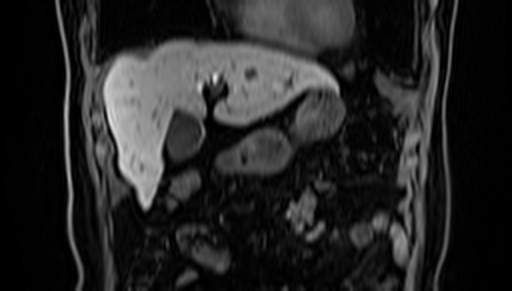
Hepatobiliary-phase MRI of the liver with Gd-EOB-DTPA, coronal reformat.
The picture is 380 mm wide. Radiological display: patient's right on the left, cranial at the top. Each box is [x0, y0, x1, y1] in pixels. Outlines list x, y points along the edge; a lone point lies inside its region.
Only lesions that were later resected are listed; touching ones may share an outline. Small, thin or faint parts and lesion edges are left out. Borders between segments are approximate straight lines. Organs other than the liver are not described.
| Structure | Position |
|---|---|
| segment II (left lateral section, superior) | outline 231,44 260,44 263,49 279,49 281,53 291,53 293,57 307,57 309,61 321,65 333,77 333,83 229,84 224,77 234,67 |
| segment III (left lateral section, inferior) | outline 230,85 313,85 313,87 303,88 286,104 277,108 274,112 267,112 265,116 259,116 257,120 247,120 245,124 230,124 228,120 220,120 216,116 216,106 230,95 |
| segment IV (left medial section) | outline 175,40 228,44 233,67 226,76 207,80 201,86 205,106 201,116 177,108 171,114 165,132 160,132 156,128 156,110 164,95 164,73 170,67 168,61 |
| segment V (right anterior section, inferior) | outline 106,105 157,105 155,128 160,133 165,133 161,146 163,168 148,205 142,204 134,183 124,176 120,168 118,146 110,128 |
| segment VIII (right anterior section, superior) | outline 167,40 173,41 173,51 167,61 169,67 163,73 165,83 159,103 106,104 104,86 116,57 120,57 122,53 135,53 137,57 142,57 144,53 158,49 |
No lesion that was later resected is cut by this slice.